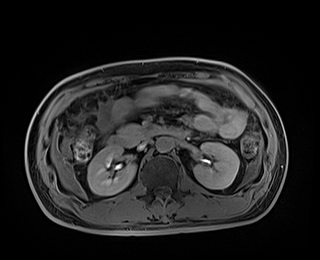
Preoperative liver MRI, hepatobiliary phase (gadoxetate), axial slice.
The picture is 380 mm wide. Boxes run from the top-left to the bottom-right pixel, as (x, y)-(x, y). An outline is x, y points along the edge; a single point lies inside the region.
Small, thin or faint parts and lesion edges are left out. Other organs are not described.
Right paraspinal muscle group (erector spinae): (80, 200)-(160, 225). The left paraspinal muscle group (erector spinae) lies at (168, 195)-(246, 219).